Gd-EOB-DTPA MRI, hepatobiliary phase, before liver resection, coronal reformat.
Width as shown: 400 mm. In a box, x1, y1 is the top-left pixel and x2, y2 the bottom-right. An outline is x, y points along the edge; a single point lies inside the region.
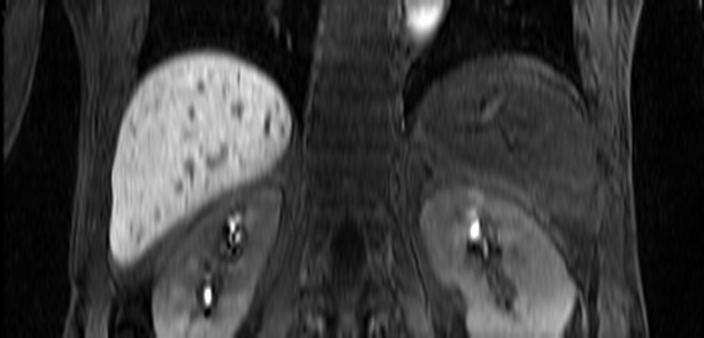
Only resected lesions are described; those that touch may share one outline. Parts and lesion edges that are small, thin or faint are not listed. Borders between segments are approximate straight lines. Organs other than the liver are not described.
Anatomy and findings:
- S6: (148, 203)
- S7: (203, 110)
No lesion that was later resected is cut by this slice.